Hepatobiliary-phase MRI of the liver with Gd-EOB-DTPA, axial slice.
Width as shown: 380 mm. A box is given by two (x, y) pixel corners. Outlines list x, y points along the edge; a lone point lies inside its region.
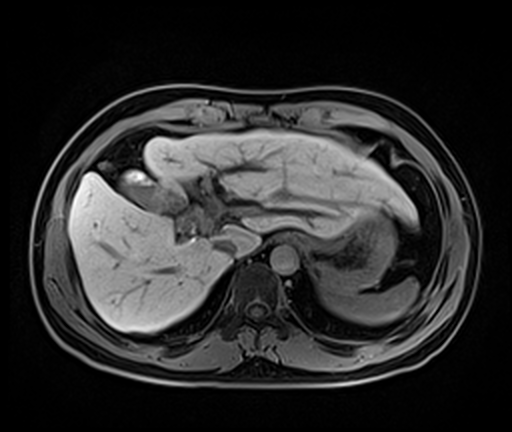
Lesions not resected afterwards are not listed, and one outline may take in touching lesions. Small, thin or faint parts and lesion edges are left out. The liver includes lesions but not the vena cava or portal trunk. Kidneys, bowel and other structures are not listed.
The liver is seen at outline (254, 130) (329, 138) (379, 164) (415, 206) (417, 227) (385, 207) (362, 205) (335, 237) (316, 237) (297, 225) (252, 231) (261, 245) (239, 257) (232, 240) (222, 239) (213, 247) (233, 259) (195, 311) (157, 329) (112, 325) (84, 293) (68, 239) (70, 206) (82, 174) (97, 174) (112, 192) (149, 210) (160, 181) (144, 157) (150, 138). The spleen occupies outline (410, 278) (419, 280) (415, 299) (391, 323) (354, 321) (346, 317) (341, 311) (334, 309) (326, 301) (328, 296) (332, 298) (377, 296). Focal liver lesion: outline (164, 188) (183, 196) (187, 206) (187, 219) (195, 222) (195, 233) (182, 233) (176, 229) (176, 216) (164, 205), 40 mm across on this slice.